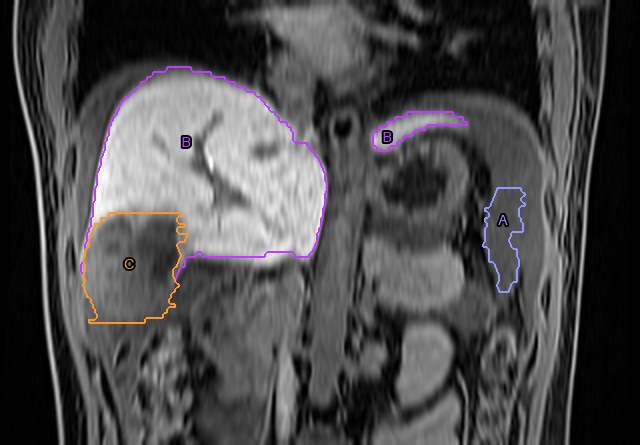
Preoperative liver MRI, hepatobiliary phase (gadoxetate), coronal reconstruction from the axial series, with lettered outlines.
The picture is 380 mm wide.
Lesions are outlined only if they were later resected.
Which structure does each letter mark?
A: spleen
B: liver
C: hepatic lesion (later resected)